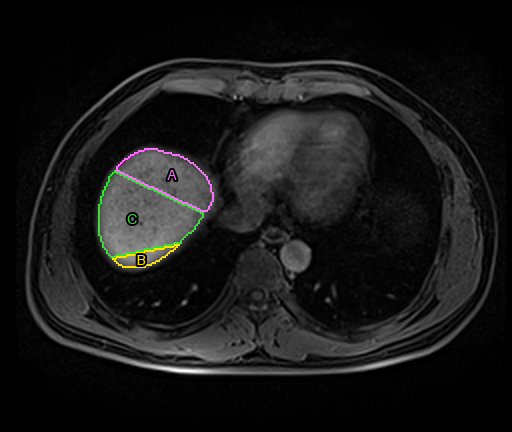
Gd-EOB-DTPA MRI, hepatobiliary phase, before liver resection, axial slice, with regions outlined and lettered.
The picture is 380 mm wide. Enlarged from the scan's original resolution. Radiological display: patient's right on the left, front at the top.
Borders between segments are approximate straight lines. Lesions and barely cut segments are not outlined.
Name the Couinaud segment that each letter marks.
A: segment 4
B: segment 7
C: segment 8